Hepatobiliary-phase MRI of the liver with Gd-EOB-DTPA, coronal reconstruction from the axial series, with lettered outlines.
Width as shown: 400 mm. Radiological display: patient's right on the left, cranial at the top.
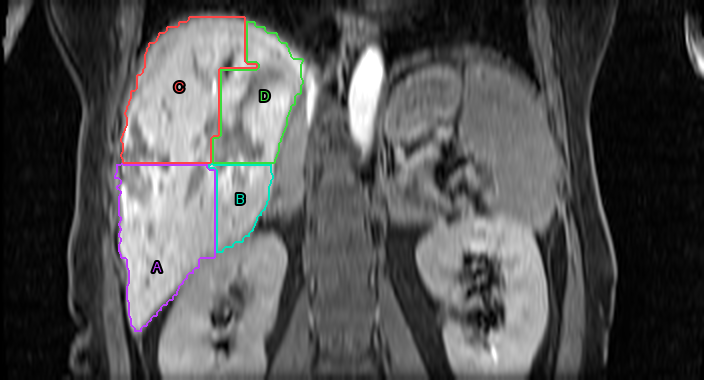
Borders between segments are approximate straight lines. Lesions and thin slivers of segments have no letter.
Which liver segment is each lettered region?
A: S5
B: S6
C: S8
D: S7